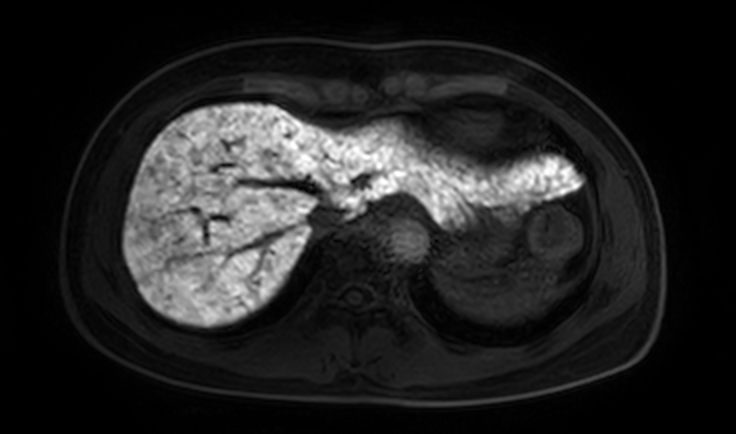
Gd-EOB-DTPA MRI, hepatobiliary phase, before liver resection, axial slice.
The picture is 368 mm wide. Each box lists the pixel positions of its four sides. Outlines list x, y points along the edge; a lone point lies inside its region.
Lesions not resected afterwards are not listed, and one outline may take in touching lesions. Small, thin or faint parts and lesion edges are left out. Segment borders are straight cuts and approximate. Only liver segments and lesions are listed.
Anatomy and findings:
- Segment 2: (375, 164)
- Segment 4: (308, 146)
- Segment 7: (218, 288)
- Segment 8: (205, 182)
- Hepatic lesion: left=526, top=208, right=585, bottom=261; longest diameter 30 mm here; darker than the surrounding parenchyma